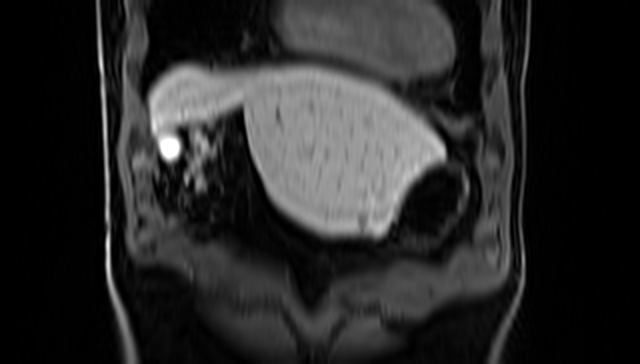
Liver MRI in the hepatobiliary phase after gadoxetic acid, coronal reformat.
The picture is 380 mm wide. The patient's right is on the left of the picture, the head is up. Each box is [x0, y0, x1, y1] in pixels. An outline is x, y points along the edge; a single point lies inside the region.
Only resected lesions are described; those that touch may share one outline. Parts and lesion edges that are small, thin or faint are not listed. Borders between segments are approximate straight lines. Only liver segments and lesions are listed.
S2 lies at (314, 89). S3 lies at (342, 173). S4: (189, 95).
No lesion that was later resected is cut by this slice.